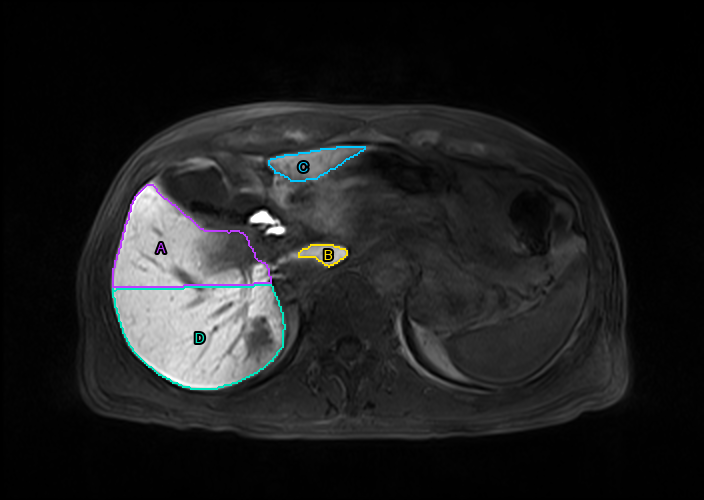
Preoperative liver MRI, hepatobiliary phase (gadoxetate), axial image, with lettered outlines.
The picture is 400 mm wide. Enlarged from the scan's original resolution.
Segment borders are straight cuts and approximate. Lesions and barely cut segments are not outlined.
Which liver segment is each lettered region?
A: Couinaud segment V
B: Couinaud segment I
C: Couinaud segment III
D: Couinaud segment VI